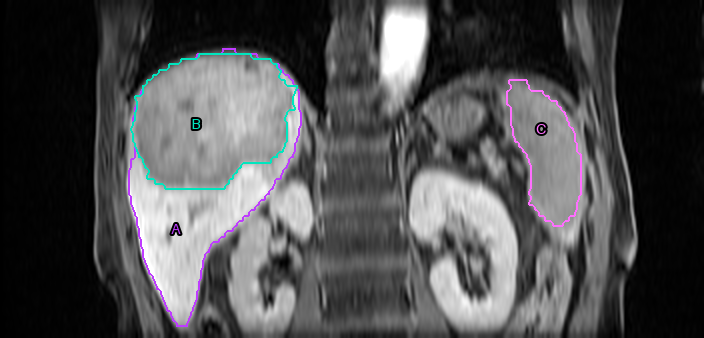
Gadoxetic acid (Gd-EOB-DTPA) enhanced liver MRI, hepatobiliary phase, coronal reconstruction from the axial series, with lettered outlines.
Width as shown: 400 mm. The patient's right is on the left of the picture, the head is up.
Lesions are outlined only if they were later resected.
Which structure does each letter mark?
A: liver
B: liver lesion (later resected)
C: spleen